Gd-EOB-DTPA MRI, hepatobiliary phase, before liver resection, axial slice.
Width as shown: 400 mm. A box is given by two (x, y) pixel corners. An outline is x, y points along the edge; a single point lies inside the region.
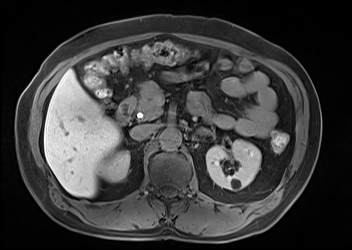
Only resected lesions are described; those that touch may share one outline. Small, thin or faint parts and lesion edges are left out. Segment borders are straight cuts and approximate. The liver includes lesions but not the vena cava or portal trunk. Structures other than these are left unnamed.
The liver lies at outline (70, 68) (72, 69) (74, 77) (82, 90) (96, 104) (102, 115) (113, 124) (118, 134) (117, 142) (102, 155) (95, 166) (95, 190) (90, 196) (75, 195) (69, 192) (57, 178) (45, 155) (44, 131) (49, 104) (59, 82). The right paraspinal musculature lies at outline (140, 200) (144, 200) (150, 206) (156, 203) (163, 206) (164, 214) (159, 219) (156, 226) (116, 228) (100, 225) (94, 222) (89, 216) (89, 213) (92, 211) (106, 209) (117, 211) (124, 205). Left paraspinal musculature: outline (174, 204) (181, 205) (187, 210) (192, 204) (206, 204) (212, 206) (216, 212) (219, 207) (241, 208) (244, 218) (241, 223) (235, 227) (216, 234) (205, 234) (202, 232) (191, 233) (177, 227) (177, 219) (174, 217) (172, 212).